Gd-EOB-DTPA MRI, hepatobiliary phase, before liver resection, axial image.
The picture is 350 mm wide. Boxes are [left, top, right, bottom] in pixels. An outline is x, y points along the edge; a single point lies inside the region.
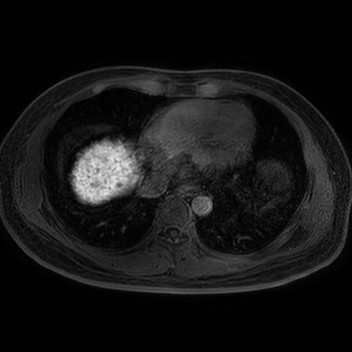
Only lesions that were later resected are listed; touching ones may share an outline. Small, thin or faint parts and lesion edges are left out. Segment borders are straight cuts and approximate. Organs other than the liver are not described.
Segment 4: outline 102,142 121,143 131,152 136,175 132,183 79,159 90,146. Segment 8: outline 79,160 131,184 124,190 99,201 83,199 76,192 73,180 73,173.
This slice passes through no resected lesion.